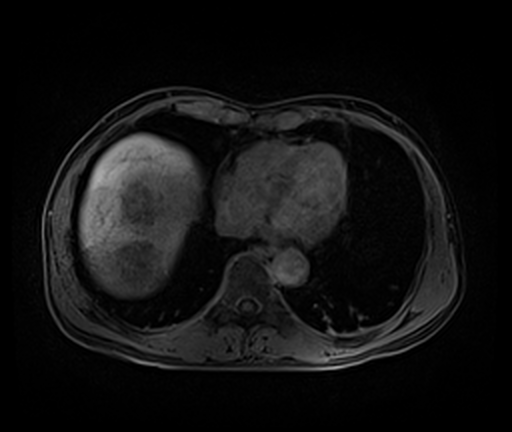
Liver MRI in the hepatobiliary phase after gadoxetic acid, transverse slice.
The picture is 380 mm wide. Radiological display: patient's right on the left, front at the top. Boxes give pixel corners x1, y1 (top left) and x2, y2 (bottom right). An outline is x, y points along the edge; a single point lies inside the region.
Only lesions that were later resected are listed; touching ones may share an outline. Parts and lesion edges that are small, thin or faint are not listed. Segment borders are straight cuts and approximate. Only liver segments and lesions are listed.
Segment 7 lies at x1=82 y1=206 x2=197 y2=295. Segment 8 occupies x1=86 y1=134 x2=197 y2=207. The hepatic lesion lies at x1=84 y1=242 x2=165 y2=295 and x1=120 y1=168 x2=197 y2=235, lying in segments 7 and 8, longest diameter 61 mm here (largest piece), darker than the surrounding parenchyma.